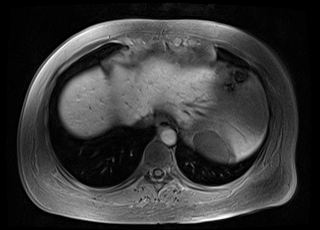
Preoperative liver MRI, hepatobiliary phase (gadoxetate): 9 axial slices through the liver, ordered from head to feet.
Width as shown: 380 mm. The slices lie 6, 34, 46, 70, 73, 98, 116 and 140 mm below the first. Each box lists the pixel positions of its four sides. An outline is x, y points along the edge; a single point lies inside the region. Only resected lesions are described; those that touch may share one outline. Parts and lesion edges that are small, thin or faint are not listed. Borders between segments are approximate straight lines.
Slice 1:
Seen here: segments 2, 4 and 8.
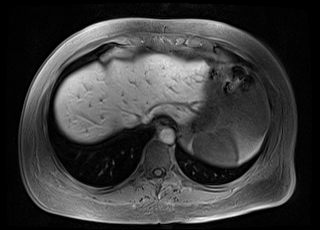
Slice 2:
Seen here: segments 2, 4, 7 and 8.
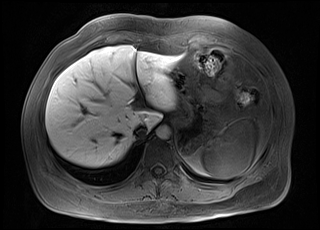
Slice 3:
Seen here: segments 1, 3, 4, 7 and 8.
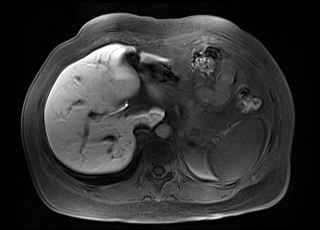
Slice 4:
Seen here: segments 1, 3, 4, 7 and 8.
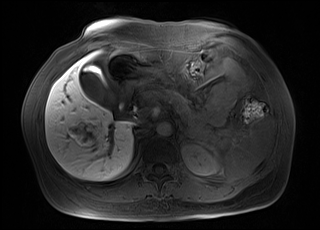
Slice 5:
Seen here: segments 5 and 6. Focal liver lesion at left=68, top=122, right=100, bottom=146, lying in segment 6 with extension into segment 5, longest diameter 40 mm here.
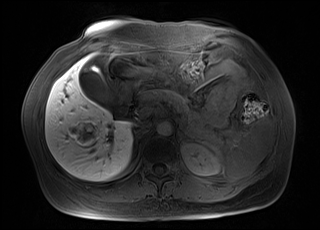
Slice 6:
Seen here: segments 5 and 6. Focal liver lesion at left=69, top=121, right=97, bottom=145, in segments 5 and 6, 36 mm across on this slice.
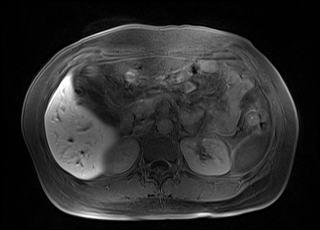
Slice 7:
Seen here: segments 5 and 6.
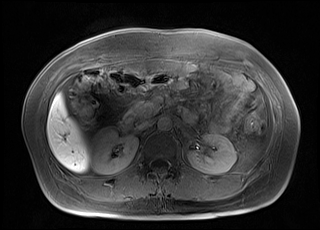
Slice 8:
Seen here: segments 5 and 6.
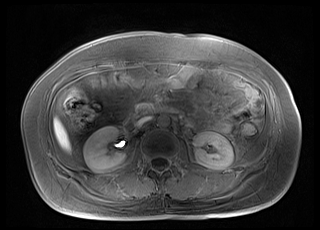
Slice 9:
Seen here: the liver.
Summary: focal liver lesion in segments 5 and 6, up to 40 mm across; later resected.